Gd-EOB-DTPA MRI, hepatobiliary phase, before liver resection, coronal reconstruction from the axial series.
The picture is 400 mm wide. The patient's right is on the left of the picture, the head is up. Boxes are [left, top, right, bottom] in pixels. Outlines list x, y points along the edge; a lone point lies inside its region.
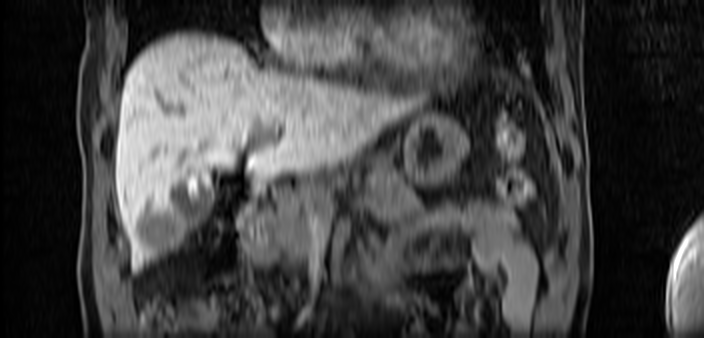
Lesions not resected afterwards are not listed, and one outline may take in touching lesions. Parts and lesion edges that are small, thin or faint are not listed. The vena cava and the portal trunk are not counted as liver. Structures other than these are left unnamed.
{"liver": "outline 171,32 228,37 263,74 300,74 353,95 423,104 395,115 390,126 381,126 372,142 338,168 277,173 257,189 246,172 248,154 241,152 234,168 181,173 169,191 185,223 181,246 133,274 116,183 120,96 136,54", "hepatic lesion": "[136, 206, 185, 257]; 29 mm across on this slice; hypointense to the surrounding liver"}